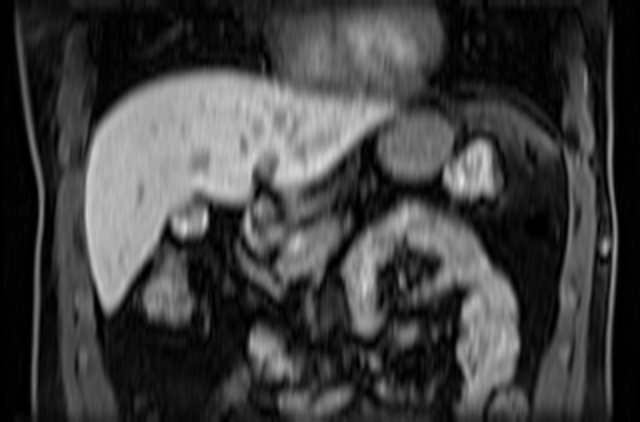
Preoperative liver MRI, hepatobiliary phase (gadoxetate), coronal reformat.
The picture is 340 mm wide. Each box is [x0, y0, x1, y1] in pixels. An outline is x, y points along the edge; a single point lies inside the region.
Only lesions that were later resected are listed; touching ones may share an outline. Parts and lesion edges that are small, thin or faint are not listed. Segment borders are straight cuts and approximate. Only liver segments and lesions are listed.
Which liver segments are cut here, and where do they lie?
S2 lies at outline 295,92 300,92 303,99 386,99 393,110 388,118 379,118 368,131 355,137 326,170 278,170 278,159 294,117. S3 is seen at outline 277,171 318,171 319,176 318,177 303,177 301,179 300,184 277,184 276,183. S4 is seen at outline 202,73 242,73 245,79 262,79 265,86 292,92 295,100 278,158 267,157 264,164 255,164 247,196 235,197 232,203 200,190 200,133 206,110. S5 is seen at outline 86,191 195,192 194,197 175,203 167,212 157,242 135,275 129,278 127,288 112,309 105,309 100,301 90,262. S8 is seen at outline 181,73 201,73 205,110 201,113 203,130 199,133 199,190 86,190 90,153 102,120 141,86 154,86 157,79 178,79.
This slice passes through no resected lesion.